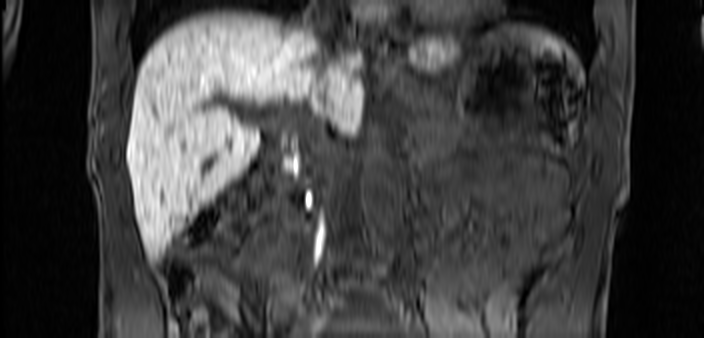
Hepatobiliary-phase MRI of the liver with Gd-EOB-DTPA, coronal reformatted image.
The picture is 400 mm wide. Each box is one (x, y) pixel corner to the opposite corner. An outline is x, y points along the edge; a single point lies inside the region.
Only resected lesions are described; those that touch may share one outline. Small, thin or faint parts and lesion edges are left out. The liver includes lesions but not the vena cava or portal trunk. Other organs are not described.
{"liver": "outline 204,11 259,11 291,32 308,32 319,48 313,54 316,78 329,58 362,53 367,64 361,75 365,120 356,136 345,136 326,115 243,115 242,121 256,121 263,133 249,167 210,205 199,207 199,215 173,239 160,263 149,263 126,167 136,70 146,48 167,26 and outline 411,42 458,42 461,61 453,62 444,73 425,73 422,68 413,68 408,61 406,54"}
This slice passes through no resected lesion.